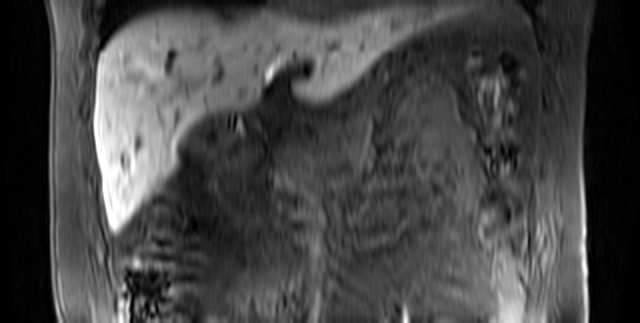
Gd-EOB-DTPA MRI, hepatobiliary phase, before liver resection, coronal reformat.
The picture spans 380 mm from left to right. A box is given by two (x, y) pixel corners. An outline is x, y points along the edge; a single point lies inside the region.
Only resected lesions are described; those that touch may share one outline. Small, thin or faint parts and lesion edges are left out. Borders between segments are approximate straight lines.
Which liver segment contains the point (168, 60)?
Segment 8.
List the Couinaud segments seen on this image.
Segments 2, 3, 4, 5 and 8.
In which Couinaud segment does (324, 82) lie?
Segment 3.
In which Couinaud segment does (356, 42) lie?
Segment 2.